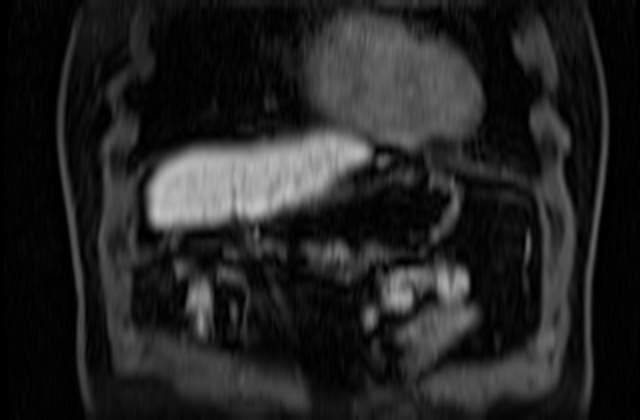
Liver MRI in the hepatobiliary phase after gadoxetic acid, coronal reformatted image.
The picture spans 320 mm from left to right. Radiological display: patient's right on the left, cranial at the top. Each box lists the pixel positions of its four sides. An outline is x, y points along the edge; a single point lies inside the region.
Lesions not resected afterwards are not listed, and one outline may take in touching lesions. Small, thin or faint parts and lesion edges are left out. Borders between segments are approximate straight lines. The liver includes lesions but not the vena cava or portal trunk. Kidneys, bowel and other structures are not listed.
Liver: left=148, top=133, right=369, bottom=223.
No resected lesion lies on this slice.